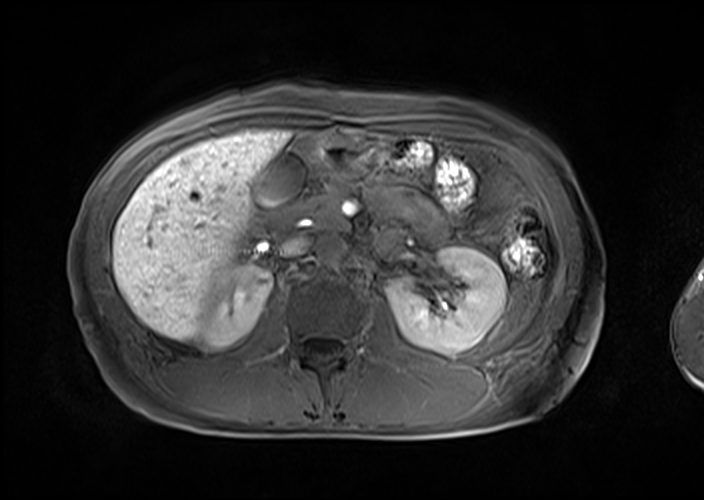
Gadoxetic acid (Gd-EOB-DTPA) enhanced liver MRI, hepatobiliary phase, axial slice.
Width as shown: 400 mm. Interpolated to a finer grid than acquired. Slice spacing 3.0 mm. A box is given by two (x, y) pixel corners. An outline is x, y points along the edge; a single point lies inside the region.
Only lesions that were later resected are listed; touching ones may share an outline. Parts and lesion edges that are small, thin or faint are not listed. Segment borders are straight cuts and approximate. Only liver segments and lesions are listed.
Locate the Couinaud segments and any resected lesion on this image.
S5: (212, 177). S6: (164, 255).
No resected lesion lies on this slice.